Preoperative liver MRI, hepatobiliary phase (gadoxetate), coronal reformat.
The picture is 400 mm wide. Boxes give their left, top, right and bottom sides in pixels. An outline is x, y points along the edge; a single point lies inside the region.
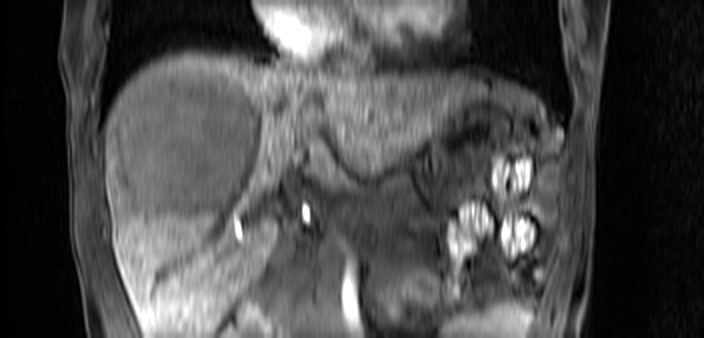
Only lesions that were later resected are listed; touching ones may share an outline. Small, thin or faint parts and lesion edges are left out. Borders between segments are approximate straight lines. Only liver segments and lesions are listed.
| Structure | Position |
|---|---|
| segment I | outline (311, 132) (323, 132) (325, 141) (339, 159) (345, 178) (355, 180) (354, 189) (325, 189) (312, 178) (306, 151) (306, 138) |
| segment II | outline (293, 79) (485, 85) (489, 98) (479, 99) (476, 105) (453, 105) (416, 147) (331, 147) (334, 138) (322, 131) (324, 117) (318, 114) (320, 107) (314, 104) (312, 91) (291, 89) |
| segment III | left=334, top=148, right=411, bottom=173 |
| segment IV | outline (290, 74) (295, 78) (289, 88) (310, 90) (313, 104) (319, 107) (317, 114) (323, 117) (321, 131) (311, 131) (305, 138) (307, 168) (284, 168) (274, 157) (278, 122) (272, 112) (280, 109) (282, 85) |
| segment V | outline (227, 200) (281, 207) (279, 230) (259, 278) (237, 286) (209, 337) (140, 337) (136, 312) (143, 306) (174, 306) (177, 296) (194, 296) (196, 270) (226, 257) (220, 239) (228, 236) |
| segment VI | outline (110, 201) (225, 201) (229, 207) (223, 212) (227, 236) (219, 239) (225, 244) (219, 249) (225, 257) (195, 270) (197, 278) (193, 283) (197, 289) (194, 295) (177, 295) (174, 305) (143, 305) (140, 311) (135, 311) (118, 273) |
| segment VII | left=104, top=53, right=257, bottom=200 |
| segment VIII | outline (226, 53) (269, 74) (289, 74) (279, 109) (271, 112) (273, 157) (283, 165) (276, 200) (228, 199) (244, 194) (238, 159) (248, 157) (252, 143) (240, 133) (258, 96) (248, 93) (254, 85) (246, 78) (232, 77) |
| liver lesion | left=110, top=53, right=263, bottom=216; lying in segment VII; measuring 99 mm on this slice; hypointense to the surrounding liver |